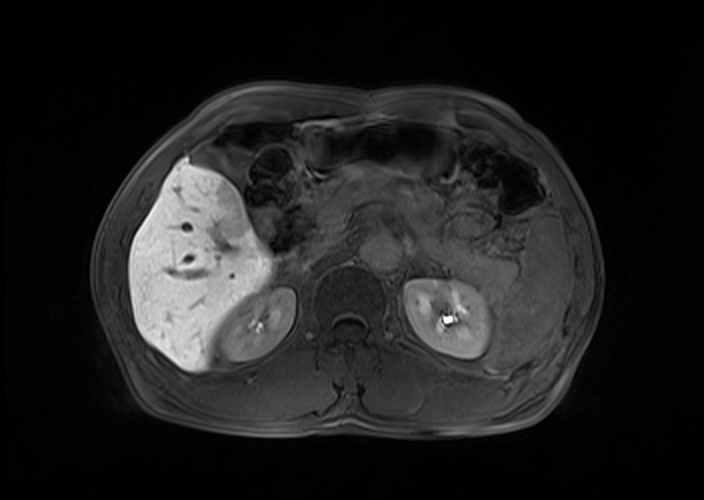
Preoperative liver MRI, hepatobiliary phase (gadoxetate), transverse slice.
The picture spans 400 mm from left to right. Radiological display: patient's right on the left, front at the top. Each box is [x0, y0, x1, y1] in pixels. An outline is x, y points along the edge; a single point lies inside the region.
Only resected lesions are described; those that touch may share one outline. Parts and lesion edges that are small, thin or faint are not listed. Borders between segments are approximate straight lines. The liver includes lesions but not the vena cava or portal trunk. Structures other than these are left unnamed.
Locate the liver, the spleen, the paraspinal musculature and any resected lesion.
The liver lies at [128, 158, 271, 371]. The spleen occupies [494, 218, 567, 363]. The right paraspinal musculature lies at [192, 354, 341, 415]. Left paraspinal musculature: [352, 352, 501, 417].
This slice passes through no resected lesion.